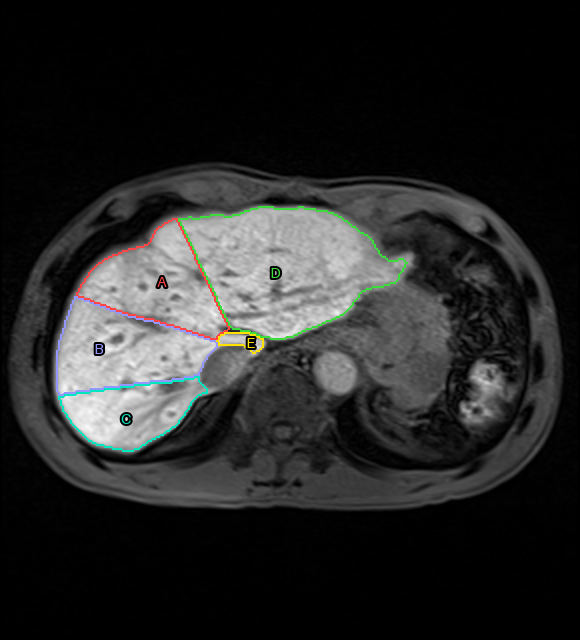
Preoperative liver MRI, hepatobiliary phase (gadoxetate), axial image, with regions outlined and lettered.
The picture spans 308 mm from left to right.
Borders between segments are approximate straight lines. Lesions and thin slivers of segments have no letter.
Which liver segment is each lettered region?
A: segment 4
B: segment 8
C: segment 7
D: segment 2
E: segment 1